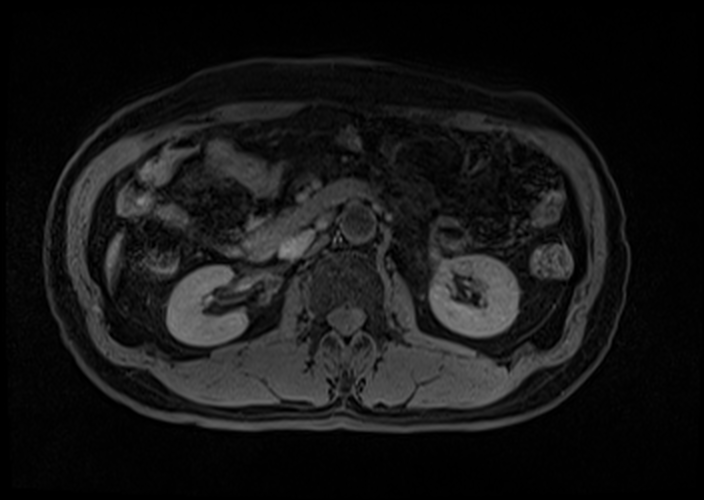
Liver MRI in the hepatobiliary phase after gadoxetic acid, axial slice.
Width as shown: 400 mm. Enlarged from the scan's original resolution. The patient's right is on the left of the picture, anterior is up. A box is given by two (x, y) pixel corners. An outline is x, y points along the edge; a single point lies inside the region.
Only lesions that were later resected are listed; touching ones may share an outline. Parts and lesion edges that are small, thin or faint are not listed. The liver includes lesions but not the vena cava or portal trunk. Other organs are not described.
{"liver": "(106, 232)-(123, 279)", "right back muscle group (paraspinal)": "(174, 344)-(339, 403)", "left back muscle group (paraspinal)": "(354, 344)-(509, 405)"}
No lesion that was later resected is cut by this slice.